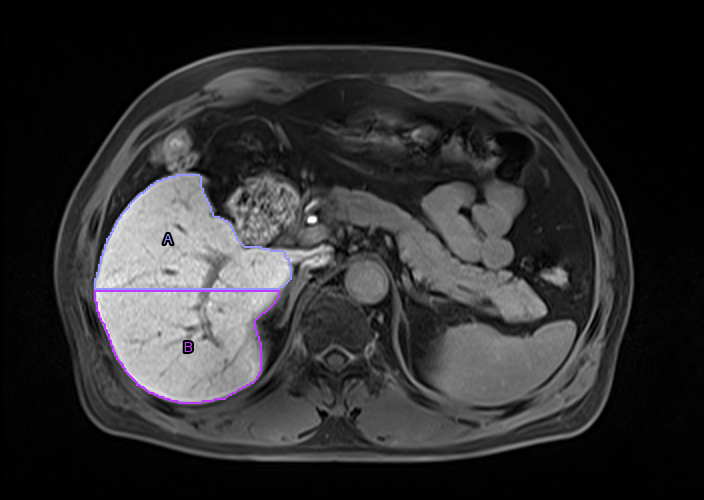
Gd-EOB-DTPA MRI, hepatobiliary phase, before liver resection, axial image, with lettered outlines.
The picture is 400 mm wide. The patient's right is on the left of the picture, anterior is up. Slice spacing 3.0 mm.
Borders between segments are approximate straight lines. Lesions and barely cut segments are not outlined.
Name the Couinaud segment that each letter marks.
A: Couinaud segment V
B: Couinaud segment VI